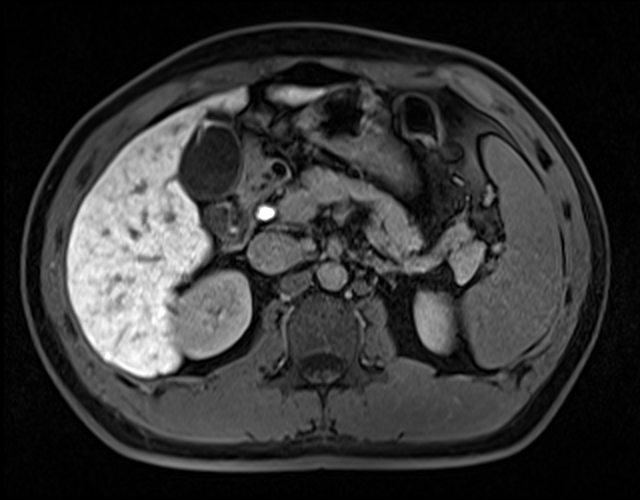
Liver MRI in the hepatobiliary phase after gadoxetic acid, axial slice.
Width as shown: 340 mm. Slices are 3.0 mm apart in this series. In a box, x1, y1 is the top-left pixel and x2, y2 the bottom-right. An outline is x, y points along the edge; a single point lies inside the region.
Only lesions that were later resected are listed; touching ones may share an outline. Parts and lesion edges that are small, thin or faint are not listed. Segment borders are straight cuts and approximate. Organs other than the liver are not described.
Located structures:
- Segment III: x1=274 y1=86 x2=319 y2=103
- Segment IV: outline 234,90 245,92 245,103 241,107 230,109 223,105 210,105 205,108 205,111 191,128 187,141 180,135 170,116 190,106 201,104 210,98
- Segment V: x1=72 y1=118 x2=207 y2=245
- Segment VI: x1=66 y1=236 x2=207 y2=375
No lesion that was later resected is cut by this slice.